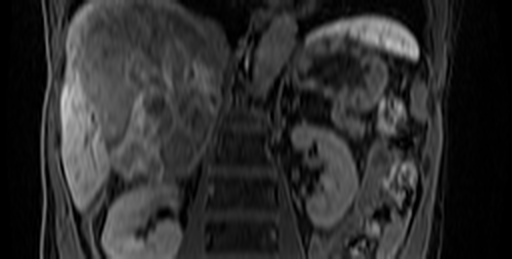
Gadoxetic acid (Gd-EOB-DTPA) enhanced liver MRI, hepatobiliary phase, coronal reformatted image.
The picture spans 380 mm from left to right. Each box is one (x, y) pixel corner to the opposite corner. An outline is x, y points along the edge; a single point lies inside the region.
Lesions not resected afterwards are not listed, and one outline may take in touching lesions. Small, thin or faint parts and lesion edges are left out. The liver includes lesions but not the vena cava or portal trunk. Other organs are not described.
The liver occupies box (60, 0) to (223, 209) and outline 349,16 388,16 390,20 404,24 407,31 419,41 417,59 409,60 407,56 387,52 381,44 363,44 354,35 319,35 317,39 304,39 315,28 331,24 333,20 347,20. The spleen lies at (410, 81) to (427, 120). The hepatic lesion is seen at (78, 0) to (223, 185), measuring 140 mm on this slice, hypointense relative to the liver.